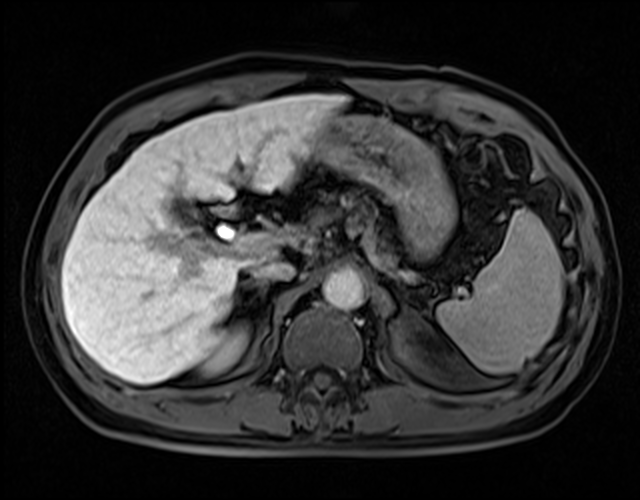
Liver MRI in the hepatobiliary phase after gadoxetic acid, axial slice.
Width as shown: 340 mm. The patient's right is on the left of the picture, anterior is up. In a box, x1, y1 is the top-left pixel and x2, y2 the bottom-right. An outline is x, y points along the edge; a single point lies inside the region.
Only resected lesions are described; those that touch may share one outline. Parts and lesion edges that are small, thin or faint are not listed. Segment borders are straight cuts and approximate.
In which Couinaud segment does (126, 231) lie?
Segment V.
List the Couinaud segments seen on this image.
Segments III, IV, V and VI.
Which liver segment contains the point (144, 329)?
Segment VI.